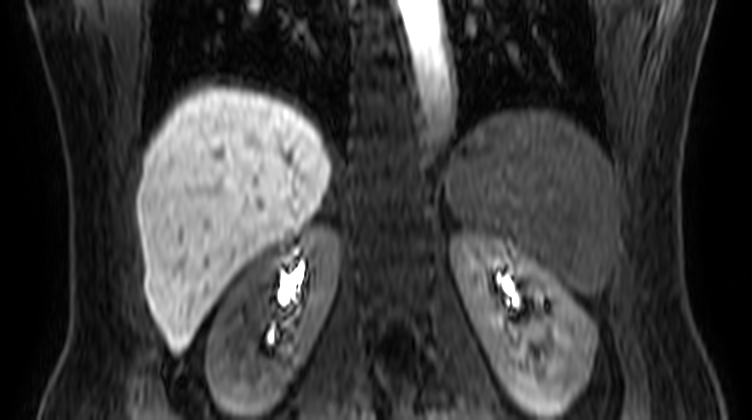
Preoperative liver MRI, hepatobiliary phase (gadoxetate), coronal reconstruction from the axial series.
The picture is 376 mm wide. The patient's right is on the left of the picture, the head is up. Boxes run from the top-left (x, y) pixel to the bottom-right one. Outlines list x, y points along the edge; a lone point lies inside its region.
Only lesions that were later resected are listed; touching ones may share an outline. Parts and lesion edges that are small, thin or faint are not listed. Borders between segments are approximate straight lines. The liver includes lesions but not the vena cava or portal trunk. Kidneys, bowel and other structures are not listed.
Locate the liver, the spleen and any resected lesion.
The liver occupies outline 207,88 252,92 292,108 315,129 329,161 329,174 313,214 296,231 289,231 247,259 221,289 189,342 180,351 173,351 152,314 144,286 146,265 138,222 138,193 152,141 185,100. The spleen is seen at outline 501,112 558,116 593,145 617,205 611,266 601,281 607,286 599,289 600,295 575,291 576,285 567,283 534,247 516,235 465,219 452,206 446,186 452,165 470,150 476,129.